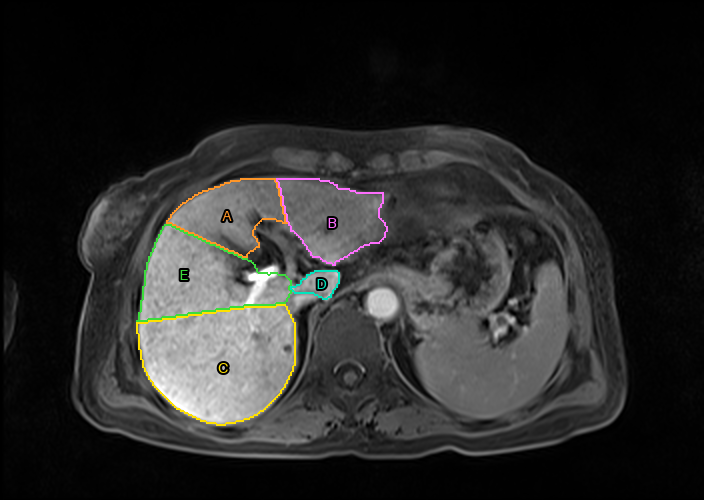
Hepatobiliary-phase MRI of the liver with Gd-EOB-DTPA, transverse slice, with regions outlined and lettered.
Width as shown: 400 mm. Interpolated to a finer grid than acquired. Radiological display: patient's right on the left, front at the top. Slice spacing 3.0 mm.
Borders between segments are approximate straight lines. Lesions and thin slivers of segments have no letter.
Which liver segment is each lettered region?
A: segment IV
B: segment III
C: segment VII
D: segment I
E: segment VIII